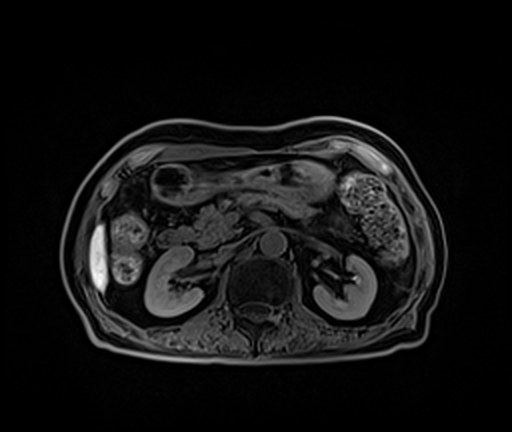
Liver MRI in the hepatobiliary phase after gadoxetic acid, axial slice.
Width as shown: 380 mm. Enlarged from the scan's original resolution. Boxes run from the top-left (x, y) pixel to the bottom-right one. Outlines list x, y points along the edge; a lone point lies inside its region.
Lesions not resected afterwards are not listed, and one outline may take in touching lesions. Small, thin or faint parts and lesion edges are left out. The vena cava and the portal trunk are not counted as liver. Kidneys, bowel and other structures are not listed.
Liver: (90, 226) to (105, 289). Right paraspinal muscle group: (154, 314) to (249, 349). Left paraspinal muscle group: (262, 308) to (357, 351).
This slice passes through no resected lesion.